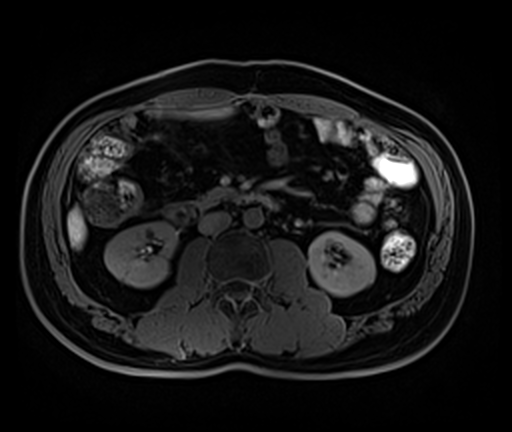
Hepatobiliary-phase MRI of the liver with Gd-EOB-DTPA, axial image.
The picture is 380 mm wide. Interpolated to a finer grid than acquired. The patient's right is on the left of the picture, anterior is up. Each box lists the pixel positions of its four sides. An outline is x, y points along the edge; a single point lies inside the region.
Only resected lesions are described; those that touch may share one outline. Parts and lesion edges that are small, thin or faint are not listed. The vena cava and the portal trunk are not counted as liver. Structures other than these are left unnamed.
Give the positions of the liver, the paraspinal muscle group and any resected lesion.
The liver occupies outline (72, 210) (77, 210) (81, 214) (81, 219) (83, 220) (83, 225) (85, 226) (85, 233) (81, 238) (81, 243) (77, 247) (72, 245) (72, 240) (70, 239) (70, 234) (68, 233) (68, 216). The right paraspinal muscle group occupies outline (202, 300) (207, 300) (227, 324) (229, 339) (223, 349) (213, 353) (196, 353) (184, 347) (185, 357) (178, 359) (165, 351) (144, 345) (138, 337) (138, 326) (142, 320) (163, 314) (182, 302) (185, 302) (188, 308) (193, 308). Left paraspinal muscle group: outline (292, 302) (302, 310) (315, 306) (328, 314) (341, 316) (345, 322) (343, 341) (321, 355) (292, 355) (295, 349) (282, 349) (281, 353) (256, 351) (250, 343) (248, 320) (269, 312) (272, 304) (285, 310).